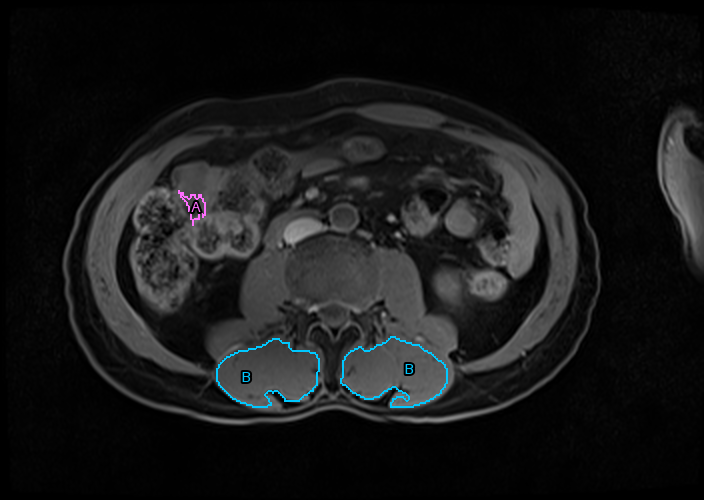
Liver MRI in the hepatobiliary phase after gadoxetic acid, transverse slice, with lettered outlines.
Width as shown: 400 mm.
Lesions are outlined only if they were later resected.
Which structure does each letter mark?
A: liver
B: paraspinal musculature